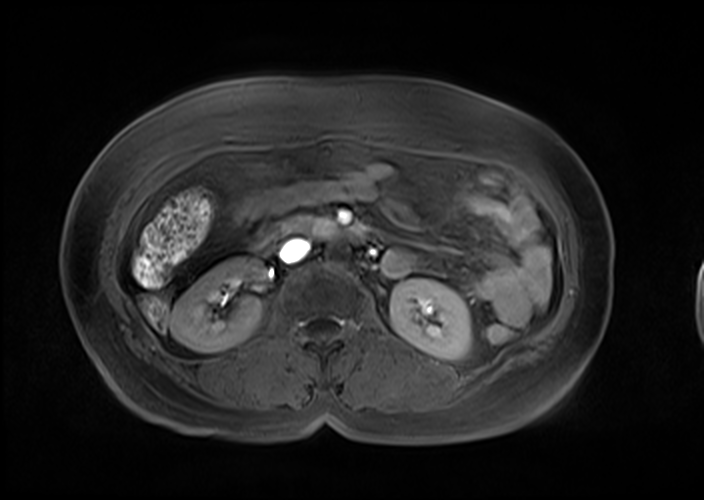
Gd-EOB-DTPA MRI, hepatobiliary phase, before liver resection, axial slice.
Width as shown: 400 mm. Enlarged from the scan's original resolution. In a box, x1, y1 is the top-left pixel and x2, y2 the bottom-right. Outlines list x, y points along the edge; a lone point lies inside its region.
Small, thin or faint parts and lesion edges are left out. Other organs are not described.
The right paraspinal musculature lies at x1=198 y1=348 x2=317 y2=409. The left paraspinal musculature lies at x1=332 y1=348 x2=459 y2=411.